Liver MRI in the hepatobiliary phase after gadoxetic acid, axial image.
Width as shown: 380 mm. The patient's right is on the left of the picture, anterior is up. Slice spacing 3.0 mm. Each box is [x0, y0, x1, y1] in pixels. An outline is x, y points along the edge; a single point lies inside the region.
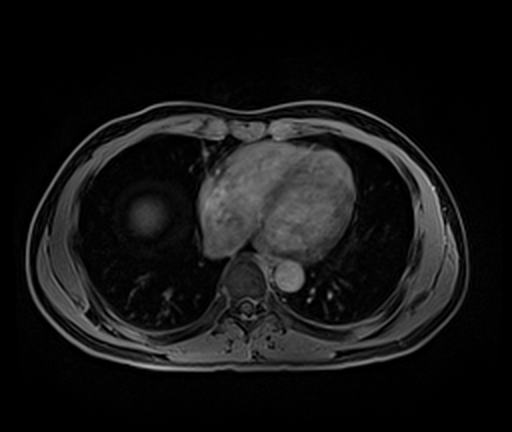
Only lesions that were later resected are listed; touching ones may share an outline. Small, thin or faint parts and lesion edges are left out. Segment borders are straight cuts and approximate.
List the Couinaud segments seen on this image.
S8.
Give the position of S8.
(145, 217).